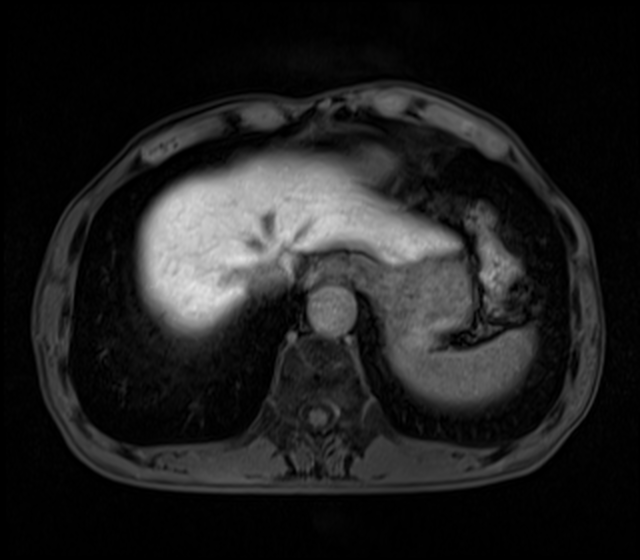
Gadoxetic acid (Gd-EOB-DTPA) enhanced liver MRI, hepatobiliary phase, transverse slice.
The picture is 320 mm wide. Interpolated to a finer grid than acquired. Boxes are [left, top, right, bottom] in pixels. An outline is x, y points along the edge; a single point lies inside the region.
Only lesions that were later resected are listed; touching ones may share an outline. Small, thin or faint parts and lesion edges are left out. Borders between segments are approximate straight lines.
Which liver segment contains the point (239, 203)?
Segment 4.
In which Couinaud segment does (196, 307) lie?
Segment 7.
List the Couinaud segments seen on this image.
Segments 2, 4, 7 and 8.
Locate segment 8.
Outline 160,202 265,252 267,257 242,267 235,279 152,295 144,279 142,232 148,216.